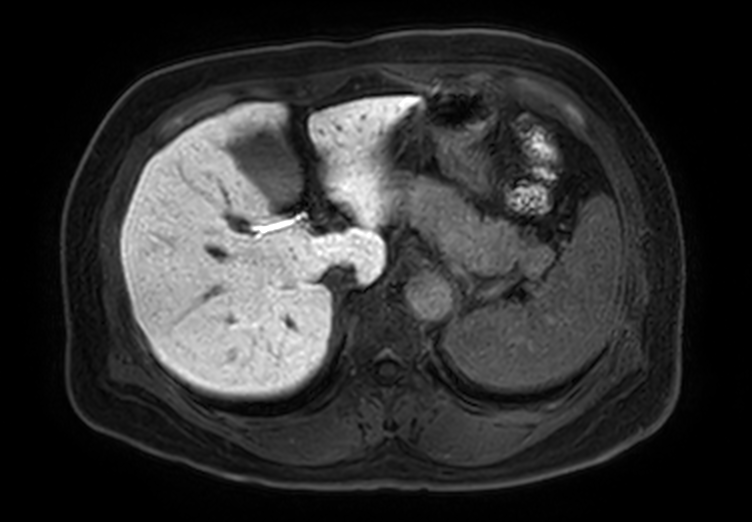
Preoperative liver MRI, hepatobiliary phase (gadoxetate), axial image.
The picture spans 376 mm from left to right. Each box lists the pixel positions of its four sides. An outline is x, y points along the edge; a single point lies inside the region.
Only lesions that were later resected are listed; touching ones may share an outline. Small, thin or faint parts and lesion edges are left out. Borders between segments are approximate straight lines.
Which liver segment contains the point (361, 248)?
Segment I (caudate lobe).
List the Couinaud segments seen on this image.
Segments I, III, IV, VII and VIII.